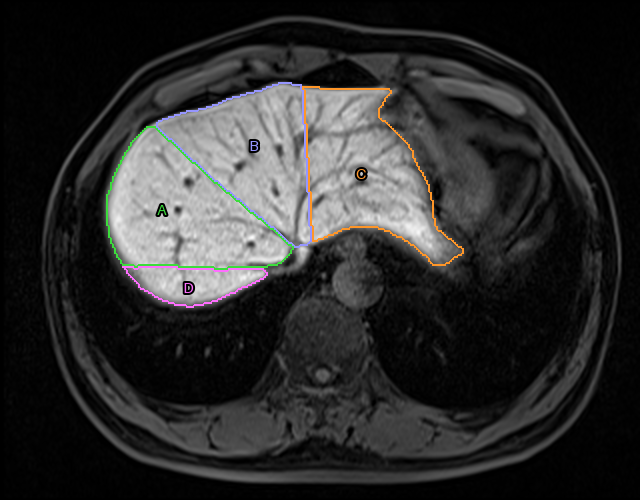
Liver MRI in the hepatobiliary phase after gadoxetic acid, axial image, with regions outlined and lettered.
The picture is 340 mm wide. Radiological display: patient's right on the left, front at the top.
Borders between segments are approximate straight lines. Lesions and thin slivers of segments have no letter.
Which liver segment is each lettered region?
A: Couinaud segment VIII
B: Couinaud segment IV
C: Couinaud segment II
D: Couinaud segment VII